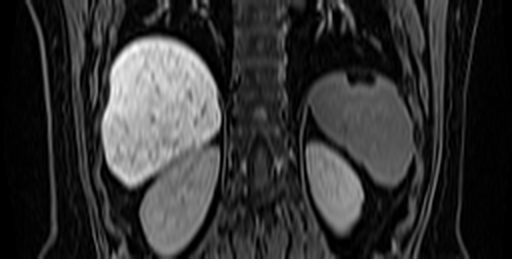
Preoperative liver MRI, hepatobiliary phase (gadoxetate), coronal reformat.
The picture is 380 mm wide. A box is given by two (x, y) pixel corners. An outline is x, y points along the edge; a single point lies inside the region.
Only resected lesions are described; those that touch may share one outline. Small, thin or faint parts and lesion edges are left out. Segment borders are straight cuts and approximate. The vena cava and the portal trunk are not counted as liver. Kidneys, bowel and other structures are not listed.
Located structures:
- Liver: (102, 36)-(219, 185)
- Spleen: (310, 77)-(415, 185)
This slice passes through no resected lesion.